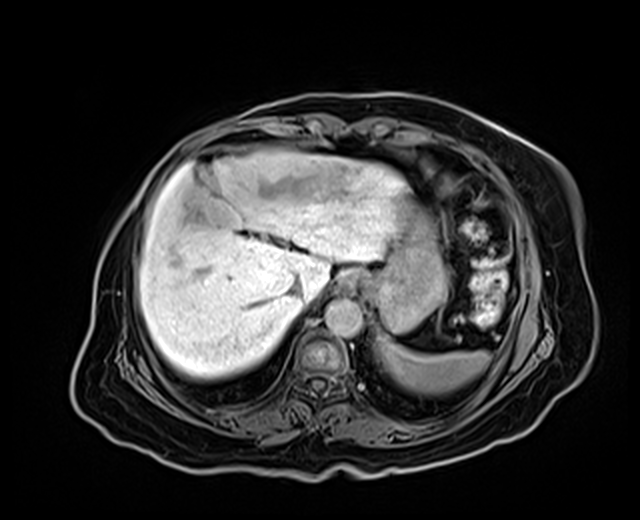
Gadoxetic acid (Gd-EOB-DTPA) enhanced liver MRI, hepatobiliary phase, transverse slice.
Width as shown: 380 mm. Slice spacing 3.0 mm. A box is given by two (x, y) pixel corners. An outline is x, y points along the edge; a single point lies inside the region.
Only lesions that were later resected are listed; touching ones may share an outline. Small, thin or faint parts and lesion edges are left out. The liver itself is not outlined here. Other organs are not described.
{"spleen": "outline (378, 344) (422, 366) (478, 354) (489, 354) (491, 361) (481, 373) (451, 393) (418, 393) (394, 383) (378, 357)", "liver lesion": "outline (312, 160) (318, 164) (343, 162) (348, 168) (361, 166) (365, 170) (365, 175) (349, 188) (353, 197) (347, 203) (296, 205) (287, 197) (271, 203) (258, 197) (256, 178) (260, 174) (272, 184) (286, 174) (301, 178); measuring 66 mm on this slice"}